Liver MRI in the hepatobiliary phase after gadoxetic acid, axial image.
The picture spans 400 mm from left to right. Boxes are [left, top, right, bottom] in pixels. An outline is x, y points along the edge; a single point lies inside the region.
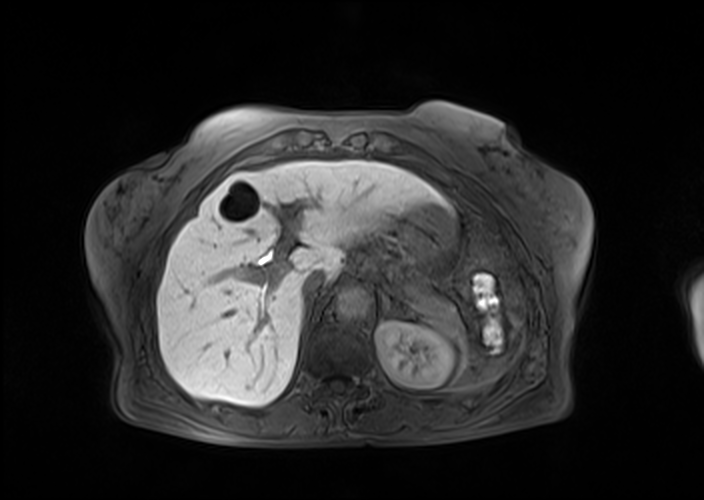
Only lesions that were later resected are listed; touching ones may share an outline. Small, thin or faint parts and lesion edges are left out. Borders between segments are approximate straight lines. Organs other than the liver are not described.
Segment I (caudate lobe) occupies outline 296,248 339,248 343,250 343,267 337,277 326,277 323,269 312,269 307,277 300,277 292,263 292,252. Segment III (left lateral section, inferior) is seen at outline 294,160 387,162 429,184 447,202 447,207 441,203 380,207 357,227 334,239 333,247 312,247 302,241 302,212 306,211 306,200 292,195 288,177 286,162. Segment IV (left medial section) occupies outline 280,162 285,162 293,201 278,203 269,210 279,222 279,235 275,239 264,239 259,231 220,209 215,201 206,199 236,172 259,172. Segment VII (right posterior section, superior) occupies outline 300,284 297,351 287,387 281,395 263,407 252,407 186,393 166,365 158,343 160,338. Segment VIII (right anterior section, superior) lies at outline 204,198 259,232 271,244 269,251 275,261 280,266 293,266 301,283 158,339 156,296 166,260 184,224 198,215.